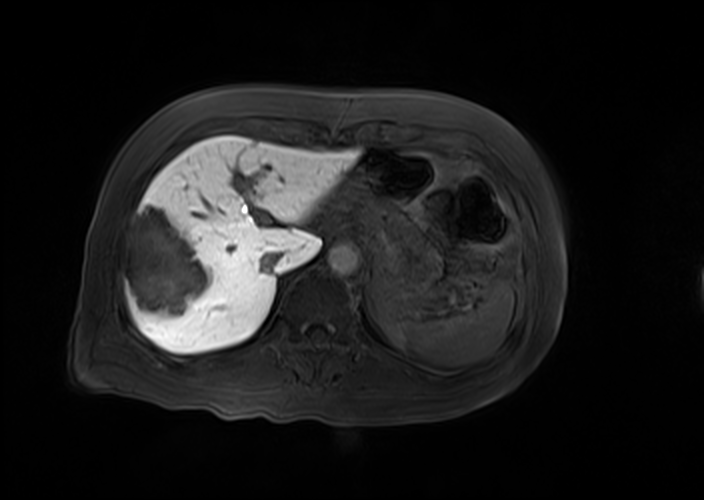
Preoperative liver MRI, hepatobiliary phase (gadoxetate), axial image.
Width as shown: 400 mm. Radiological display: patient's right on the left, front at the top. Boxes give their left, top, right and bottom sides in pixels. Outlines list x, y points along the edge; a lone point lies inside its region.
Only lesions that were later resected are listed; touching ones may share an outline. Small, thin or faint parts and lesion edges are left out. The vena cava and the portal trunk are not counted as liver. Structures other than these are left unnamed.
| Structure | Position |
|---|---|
| liver | left=124, top=134, right=363, bottom=353 |
| spleen | outline (500, 290) (511, 294) (507, 325) (497, 345) (481, 357) (459, 365) (446, 365) (418, 353) (414, 342) (408, 339) (408, 326) (414, 324) (441, 324) (468, 314) (485, 314) (490, 300) |
| hepatic lesion | left=126, top=204, right=211, bottom=315; measuring 66 mm on this slice; hypointense to the surrounding liver |